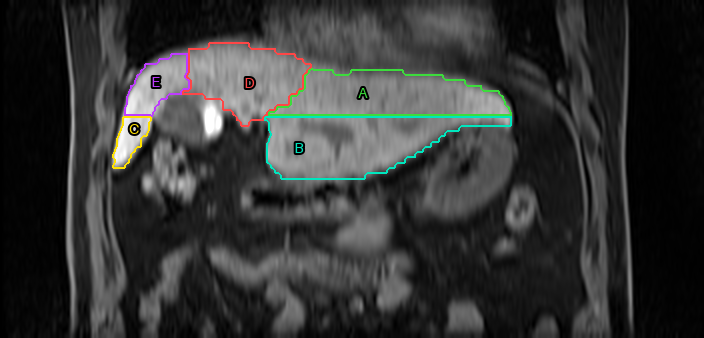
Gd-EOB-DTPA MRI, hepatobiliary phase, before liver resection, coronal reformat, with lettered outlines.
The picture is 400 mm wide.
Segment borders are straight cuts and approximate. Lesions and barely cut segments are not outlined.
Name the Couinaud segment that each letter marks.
A: segment II (left lateral section, superior)
B: segment III (left lateral section, inferior)
C: segment V (right anterior section, inferior)
D: segment IV (left medial section)
E: segment VIII (right anterior section, superior)